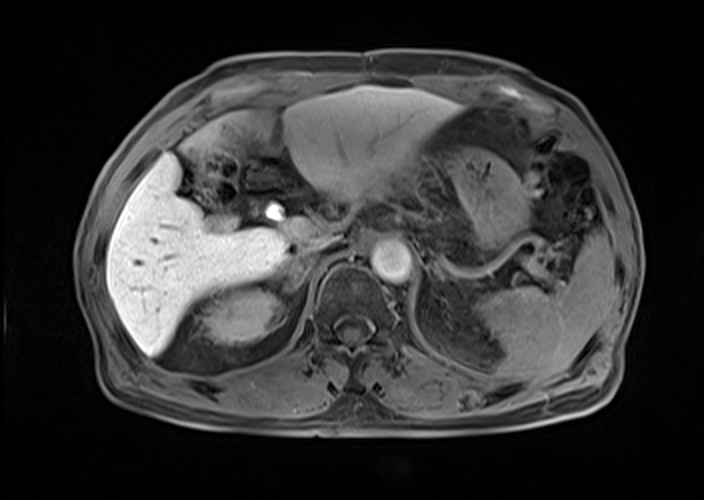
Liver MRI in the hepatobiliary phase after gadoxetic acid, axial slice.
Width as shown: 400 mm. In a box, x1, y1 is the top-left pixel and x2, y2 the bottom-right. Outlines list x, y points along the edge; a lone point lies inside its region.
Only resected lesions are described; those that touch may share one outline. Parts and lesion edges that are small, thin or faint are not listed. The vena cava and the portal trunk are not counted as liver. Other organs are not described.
Liver: outline 164,152 171,152 179,160 181,183 175,188 175,195 199,208 203,227 210,234 271,228 285,236 289,247 285,248 285,259 271,275 196,299 179,316 163,353 148,357 124,329 108,295 106,254 110,236 130,194 and point (199, 142) and outline 356,86 419,88 463,107 459,113 442,121 377,191 355,201 340,201 329,191 312,185 294,165 284,141 282,112 290,104. Spleen: outline 596,236 607,244 607,295 599,317 567,359 516,361 490,327 484,310 496,298 520,288 547,296 567,286 576,275 580,254.
No lesion that was later resected is cut by this slice.